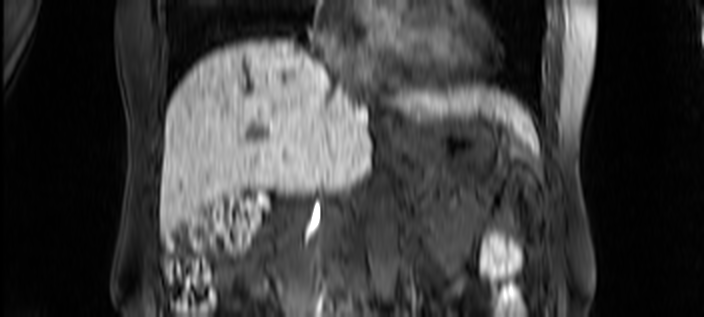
Hepatobiliary-phase MRI of the liver with Gd-EOB-DTPA, coronal reformatted image.
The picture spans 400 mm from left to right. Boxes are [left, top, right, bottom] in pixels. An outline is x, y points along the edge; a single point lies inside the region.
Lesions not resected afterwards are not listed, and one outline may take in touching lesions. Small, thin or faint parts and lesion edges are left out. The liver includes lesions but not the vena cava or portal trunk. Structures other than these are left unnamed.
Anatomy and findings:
- Liver: box [160, 42, 371, 237] and point (414, 102) and point (520, 119)
- Spleen: outline 523,169 529,170 523,178 529,181 533,194 541,196 537,212 541,220 533,231 542,247 522,241 520,217 510,215 512,202 504,194
No lesion that was later resected is cut by this slice.